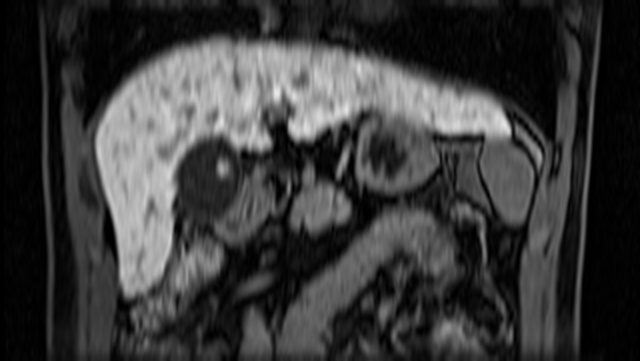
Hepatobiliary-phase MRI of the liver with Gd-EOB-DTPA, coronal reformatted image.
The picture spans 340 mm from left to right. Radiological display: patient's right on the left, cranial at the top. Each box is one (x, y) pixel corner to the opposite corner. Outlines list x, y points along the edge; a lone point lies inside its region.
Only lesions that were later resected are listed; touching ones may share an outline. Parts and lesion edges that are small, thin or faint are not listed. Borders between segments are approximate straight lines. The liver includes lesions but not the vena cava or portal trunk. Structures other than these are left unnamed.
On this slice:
- Liver: outline 219,34 251,45 324,45 378,56 437,85 478,90 495,102 509,133 447,134 361,106 297,140 292,102 265,106 259,128 266,146 233,146 224,134 205,134 183,153 161,274 142,292 125,292 96,156 108,102 155,56
- Spleen: (480, 135) to (529, 225)
This slice passes through no resected lesion.